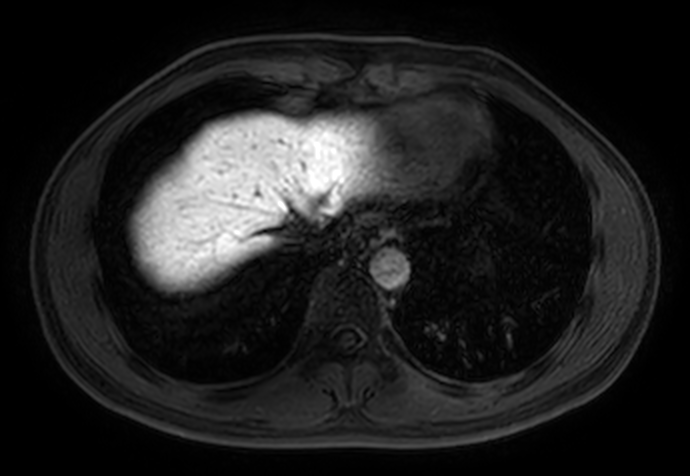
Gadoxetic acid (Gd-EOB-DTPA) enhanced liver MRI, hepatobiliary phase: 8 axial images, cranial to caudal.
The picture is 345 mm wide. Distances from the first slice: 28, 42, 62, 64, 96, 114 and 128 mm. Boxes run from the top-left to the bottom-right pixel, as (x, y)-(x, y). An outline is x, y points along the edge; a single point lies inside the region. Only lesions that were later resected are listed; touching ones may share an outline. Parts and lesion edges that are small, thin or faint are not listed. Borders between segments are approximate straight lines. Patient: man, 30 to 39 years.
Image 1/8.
Shows segments II, IV, VII and VIII.
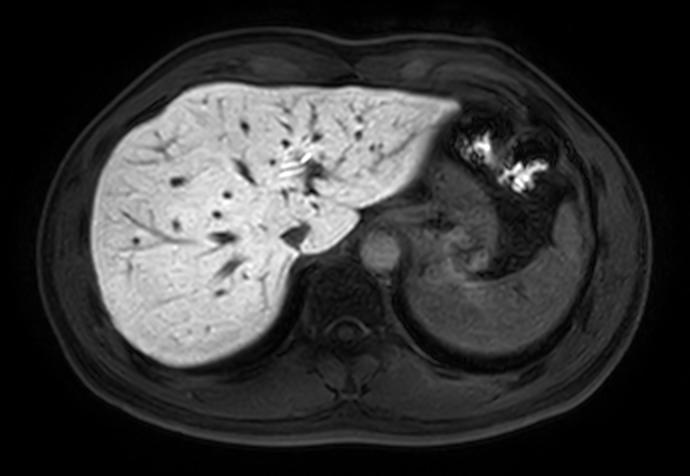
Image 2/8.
Shows segments I, II, IV, VII and VIII.
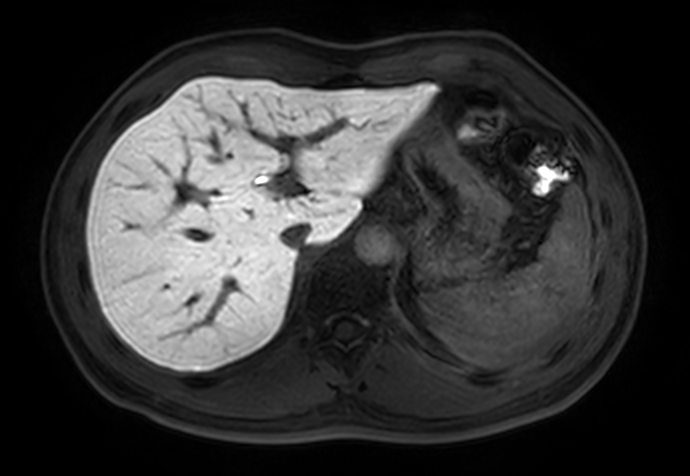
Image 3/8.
Shows segments I, III, IV, VII and VIII.
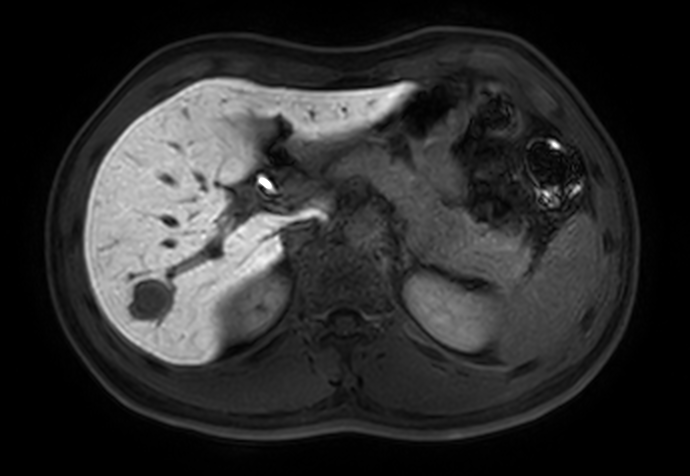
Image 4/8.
Shows segments III, IV, V and VI. Focal liver lesion at (130, 280)-(171, 319), lying in segment VI, 23 mm across on this slice, hypointense to the surrounding liver.
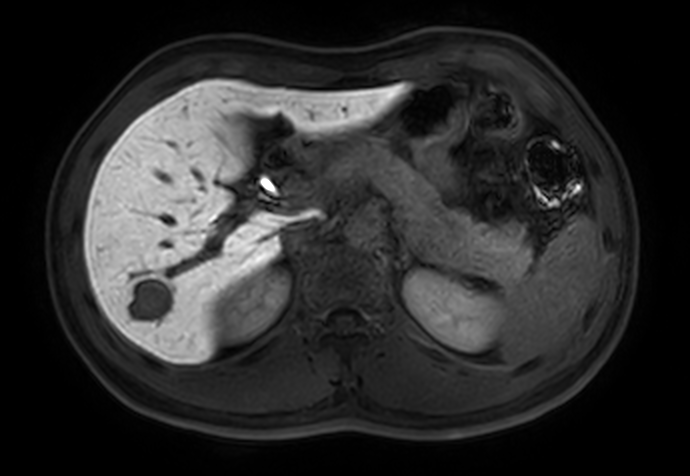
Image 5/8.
Shows segments III, IV, V and VI. Focal liver lesion at (128, 278)-(173, 321), located in segment VI, 25 mm across on this slice, hypointense to the surrounding liver.
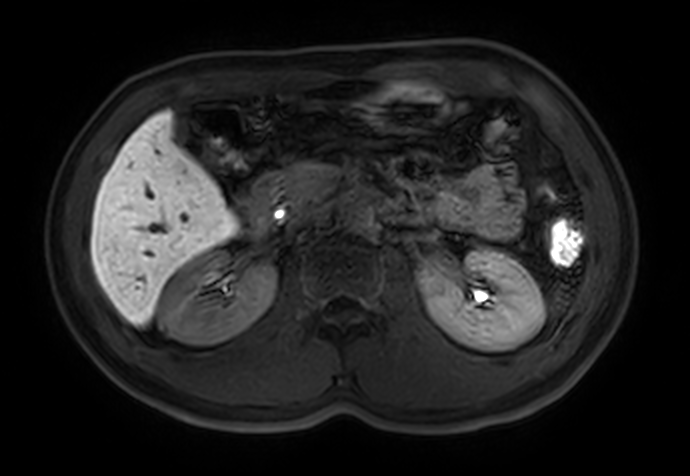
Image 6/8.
Shows segments V and VI.
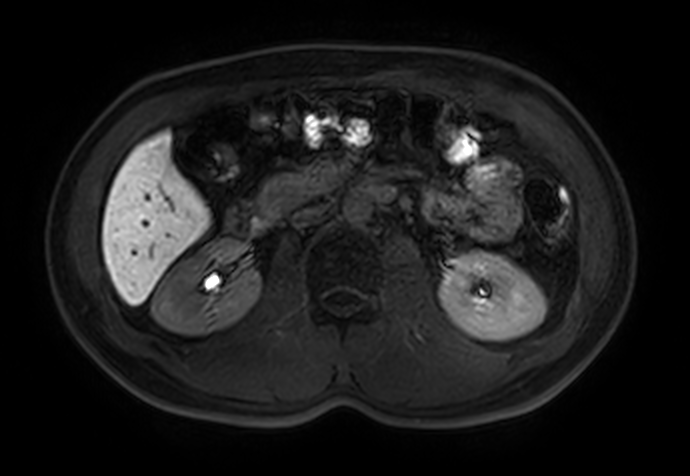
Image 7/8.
Shows segments V and VI.
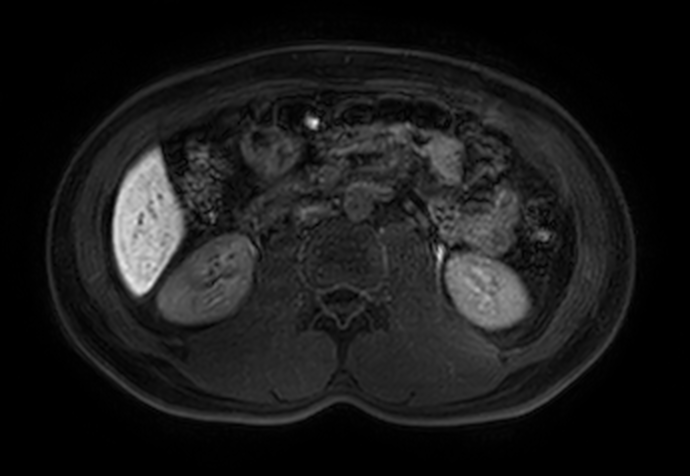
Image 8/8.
Shows the liver.
Overall: focal liver lesion in segment VI, up to 25 mm across; later resected. Histology of the resected specimen: hepatocellular carcinoma.